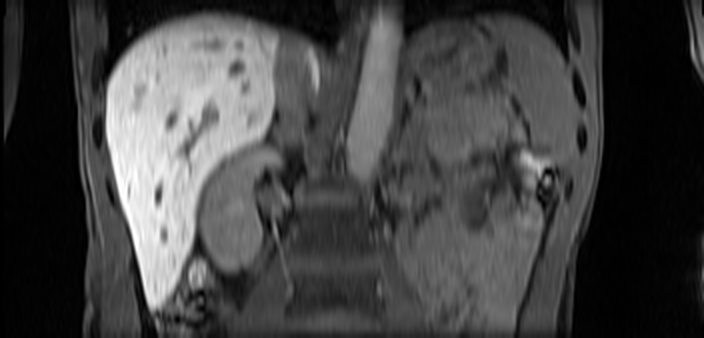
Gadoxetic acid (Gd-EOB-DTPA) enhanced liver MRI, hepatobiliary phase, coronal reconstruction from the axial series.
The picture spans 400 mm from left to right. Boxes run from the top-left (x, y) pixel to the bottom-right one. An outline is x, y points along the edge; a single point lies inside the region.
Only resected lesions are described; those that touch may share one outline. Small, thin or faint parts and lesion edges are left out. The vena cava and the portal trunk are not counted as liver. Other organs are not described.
The liver occupies box (106, 16) to (279, 311) and point (311, 64). The spleen occupies (500, 21) to (569, 157). Liver lesion: (320, 85) to (351, 94), 18 mm across on this slice, hypointense relative to the liver.